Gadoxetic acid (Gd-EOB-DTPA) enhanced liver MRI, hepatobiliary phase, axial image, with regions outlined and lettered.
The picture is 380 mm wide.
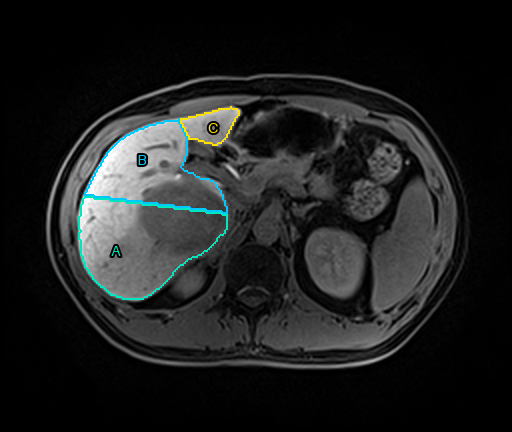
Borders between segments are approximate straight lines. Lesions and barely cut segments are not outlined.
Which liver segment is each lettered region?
A: S6
B: S5
C: S4